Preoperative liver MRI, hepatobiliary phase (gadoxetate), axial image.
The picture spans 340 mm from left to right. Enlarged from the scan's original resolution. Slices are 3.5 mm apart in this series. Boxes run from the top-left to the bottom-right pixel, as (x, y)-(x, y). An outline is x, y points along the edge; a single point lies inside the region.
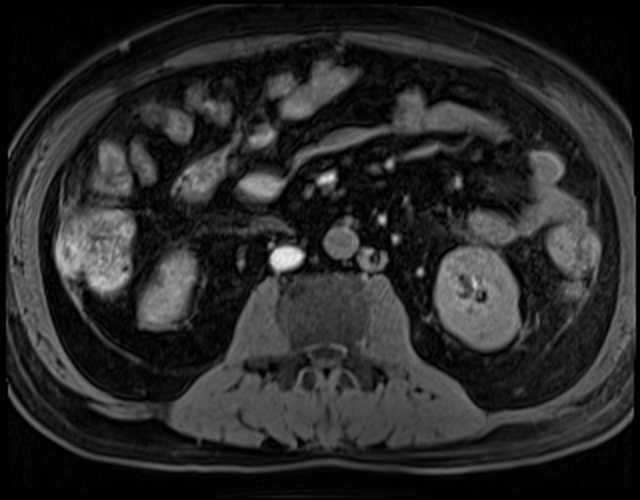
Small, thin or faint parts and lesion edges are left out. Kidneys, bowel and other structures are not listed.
The right paraspinal muscle group is seen at (172, 376)-(315, 443). Left paraspinal muscle group: (340, 384)-(481, 441).